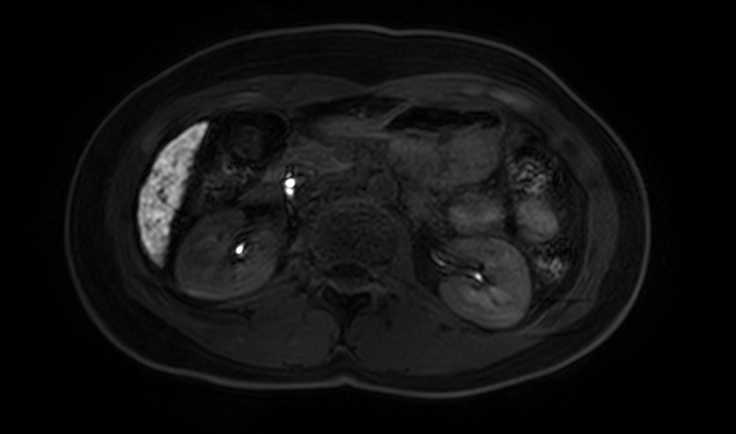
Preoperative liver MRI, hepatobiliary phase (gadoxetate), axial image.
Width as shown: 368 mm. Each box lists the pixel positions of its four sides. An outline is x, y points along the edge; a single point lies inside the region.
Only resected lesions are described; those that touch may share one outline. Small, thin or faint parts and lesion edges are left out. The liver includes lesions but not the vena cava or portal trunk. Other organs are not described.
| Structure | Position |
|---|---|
| liver | outline (198, 126) (205, 127) (195, 140) (195, 147) (189, 158) (181, 188) (181, 201) (173, 210) (169, 220) (169, 243) (162, 265) (148, 253) (144, 245) (140, 225) (140, 198) (150, 181) (150, 172) (156, 156) (182, 132) |
| right paraspinal musculature | outline (276, 294) (299, 294) (309, 300) (312, 308) (337, 318) (339, 335) (325, 359) (317, 363) (254, 363) (208, 343) (196, 331) (198, 322) (206, 326) (245, 326) (252, 314) |
| left paraspinal musculature | outline (400, 302) (433, 312) (446, 330) (499, 338) (501, 345) (483, 361) (449, 369) (380, 369) (368, 365) (358, 355) (354, 324) (364, 314) (385, 316) |